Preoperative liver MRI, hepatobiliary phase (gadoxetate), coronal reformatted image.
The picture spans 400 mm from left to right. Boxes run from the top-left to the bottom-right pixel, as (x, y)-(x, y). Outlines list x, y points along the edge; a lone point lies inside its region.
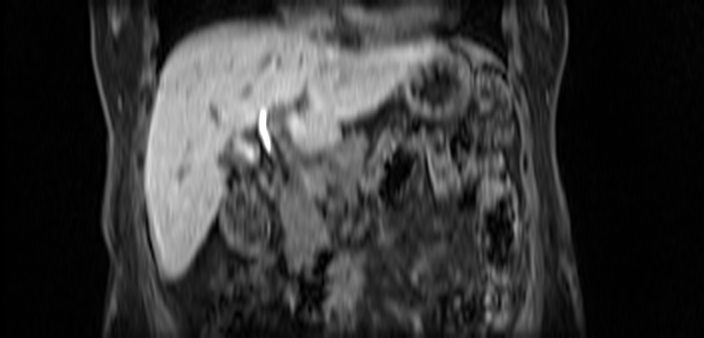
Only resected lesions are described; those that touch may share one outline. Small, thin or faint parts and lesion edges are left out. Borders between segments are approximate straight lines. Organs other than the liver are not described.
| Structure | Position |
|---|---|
| segment I | (303, 134) |
| segment II | (331, 79) |
| segment III | (323, 116) |
| segment IV | (281, 85) |
| segment V | (184, 187) |
| segment VIII | (203, 88) |
No lesion that was later resected is cut by this slice.